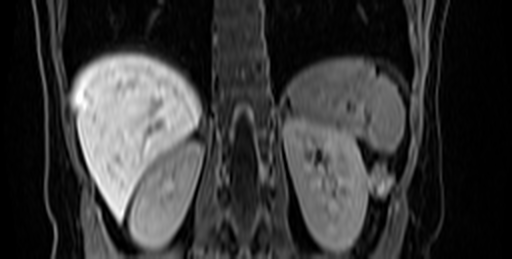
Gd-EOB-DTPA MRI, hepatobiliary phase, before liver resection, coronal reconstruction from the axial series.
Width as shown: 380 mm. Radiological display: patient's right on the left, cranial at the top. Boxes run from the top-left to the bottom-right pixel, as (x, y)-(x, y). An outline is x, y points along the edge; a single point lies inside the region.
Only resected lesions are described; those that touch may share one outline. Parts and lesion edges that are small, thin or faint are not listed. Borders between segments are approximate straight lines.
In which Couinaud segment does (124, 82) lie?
Segment VII.
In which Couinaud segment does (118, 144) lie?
Segment VI.
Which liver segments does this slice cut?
Segments VI and VII.